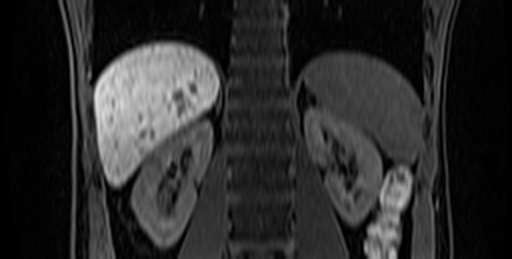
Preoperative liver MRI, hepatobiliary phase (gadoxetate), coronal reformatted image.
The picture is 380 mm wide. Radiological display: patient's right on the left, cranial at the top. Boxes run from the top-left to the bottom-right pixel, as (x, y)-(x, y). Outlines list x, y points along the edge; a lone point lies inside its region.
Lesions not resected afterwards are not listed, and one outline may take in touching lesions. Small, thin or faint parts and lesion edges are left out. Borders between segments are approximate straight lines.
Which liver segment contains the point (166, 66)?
Segment VII.
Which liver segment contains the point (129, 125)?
Segment VI.
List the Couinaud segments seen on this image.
Segments VI and VII.